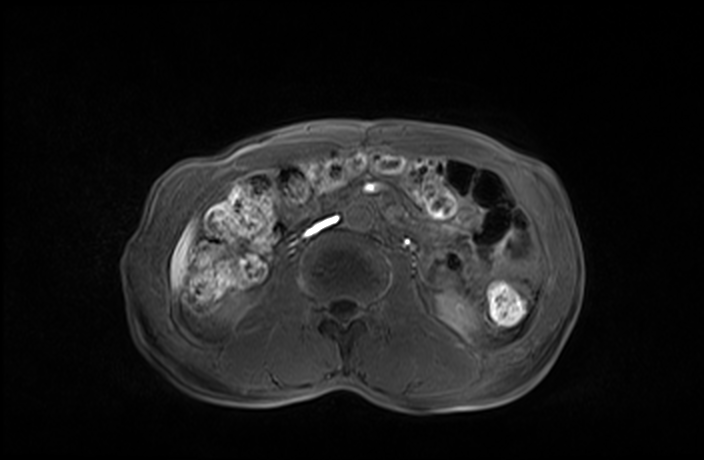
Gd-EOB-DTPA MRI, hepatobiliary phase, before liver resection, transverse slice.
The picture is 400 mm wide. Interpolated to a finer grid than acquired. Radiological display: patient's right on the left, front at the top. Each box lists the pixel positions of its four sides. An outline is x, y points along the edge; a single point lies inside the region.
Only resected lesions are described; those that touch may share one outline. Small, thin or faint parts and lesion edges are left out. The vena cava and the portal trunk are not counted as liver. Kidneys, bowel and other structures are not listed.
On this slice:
- Liver: left=170, top=226, right=191, bottom=289
- Right paraspinal musculature: (293, 360)
- Left paraspinal musculature: left=354, top=336, right=475, bottom=393
This slice passes through no resected lesion.